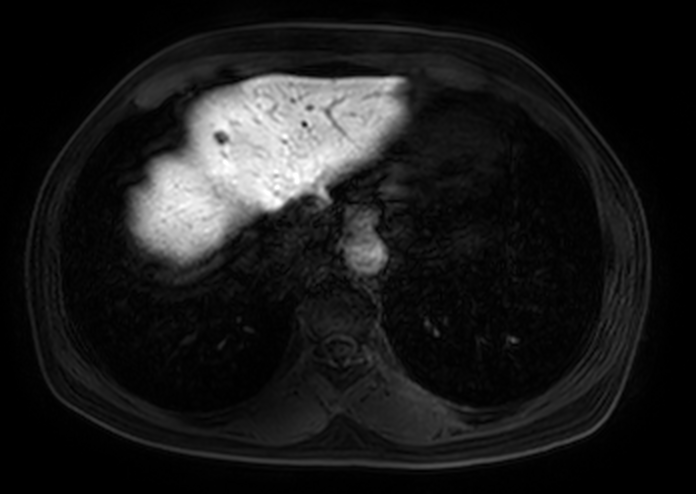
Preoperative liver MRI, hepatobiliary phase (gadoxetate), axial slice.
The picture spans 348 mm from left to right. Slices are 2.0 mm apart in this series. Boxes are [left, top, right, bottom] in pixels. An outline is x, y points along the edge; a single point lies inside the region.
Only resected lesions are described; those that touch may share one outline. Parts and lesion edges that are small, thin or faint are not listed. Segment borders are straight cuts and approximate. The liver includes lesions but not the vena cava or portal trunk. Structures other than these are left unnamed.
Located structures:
- Liver: [128, 74, 407, 265]